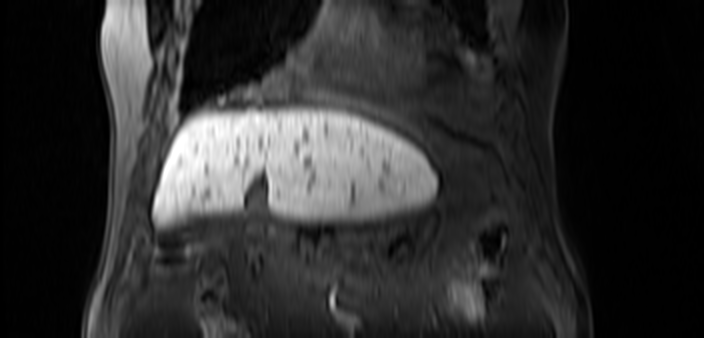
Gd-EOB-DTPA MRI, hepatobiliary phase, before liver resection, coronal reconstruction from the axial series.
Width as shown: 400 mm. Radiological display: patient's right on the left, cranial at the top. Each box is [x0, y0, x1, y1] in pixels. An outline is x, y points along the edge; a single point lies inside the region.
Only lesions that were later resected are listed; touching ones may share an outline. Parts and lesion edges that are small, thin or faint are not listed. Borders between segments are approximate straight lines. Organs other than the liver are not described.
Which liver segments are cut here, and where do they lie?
Segment II lies at outline 306,111 350,111 353,116 362,116 364,121 374,121 377,127 388,127 393,137 413,143 431,168 266,168 275,158 286,157 286,143 298,135. Segment III lies at outline 265,169 434,169 439,188 430,205 423,205 420,210 403,210 400,216 380,216 378,221 277,221 268,209. Segment IV lies at outline 199,111 305,114 297,135 285,143 285,157 275,157 263,173 253,175 244,210 213,210 210,216 171,221 174,180 163,179 162,170 186,122. Segment V lies at outline 161,179 173,180 173,183 169,186 169,194 171,199 167,202 169,207 169,220 161,221 157,226 156,217 154,215 154,202 160,188.
This slice passes through no resected lesion.